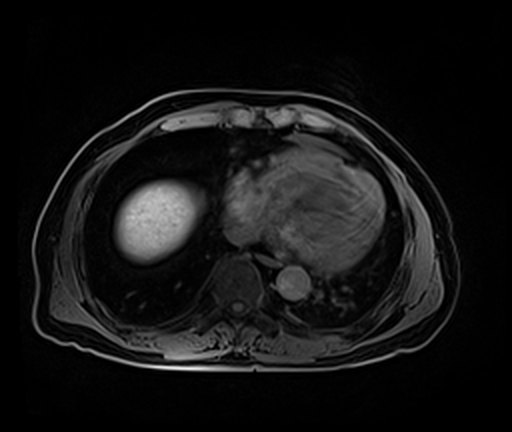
Gd-EOB-DTPA MRI, hepatobiliary phase, before liver resection, transverse slice.
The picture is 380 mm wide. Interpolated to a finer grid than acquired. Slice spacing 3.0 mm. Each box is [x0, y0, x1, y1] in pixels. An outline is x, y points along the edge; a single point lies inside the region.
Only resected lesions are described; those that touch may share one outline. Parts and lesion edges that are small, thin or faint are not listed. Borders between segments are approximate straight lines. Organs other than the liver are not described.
{"segment 4": "outline 154,184 175,184 185,188 195,198 197,204 193,217 179,207 168,203 159,195 152,193 148,188", "segment 7": "outline 126,248 145,248 146,250 167,250 167,251 164,251 163,253 156,255 155,257 150,257 149,259 140,259 139,257 134,257 133,255 130,255 126,251", "segment 8": "outline 144,188 191,216 191,225 187,233 171,249 124,247 120,243 120,214 128,200"}